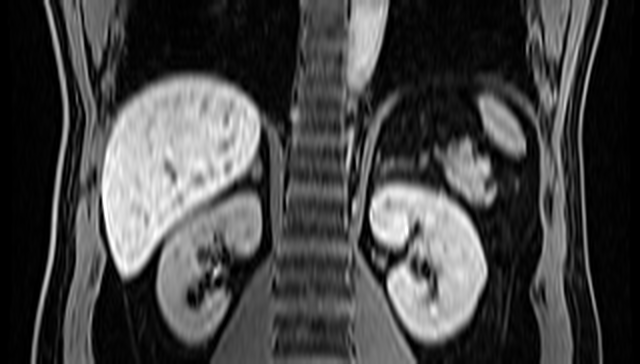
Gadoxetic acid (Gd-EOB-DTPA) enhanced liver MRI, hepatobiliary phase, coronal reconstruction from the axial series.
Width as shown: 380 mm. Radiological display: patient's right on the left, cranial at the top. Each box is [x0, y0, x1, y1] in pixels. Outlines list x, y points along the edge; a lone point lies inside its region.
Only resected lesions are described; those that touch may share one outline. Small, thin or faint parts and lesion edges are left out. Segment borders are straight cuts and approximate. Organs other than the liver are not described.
{"segment VI": "outline 105,161 247,162 247,165 226,186 221,186 204,201 189,206 183,216 167,226 137,271 125,277 106,231 102,200", "segment VII": "[106, 71, 259, 161]"}